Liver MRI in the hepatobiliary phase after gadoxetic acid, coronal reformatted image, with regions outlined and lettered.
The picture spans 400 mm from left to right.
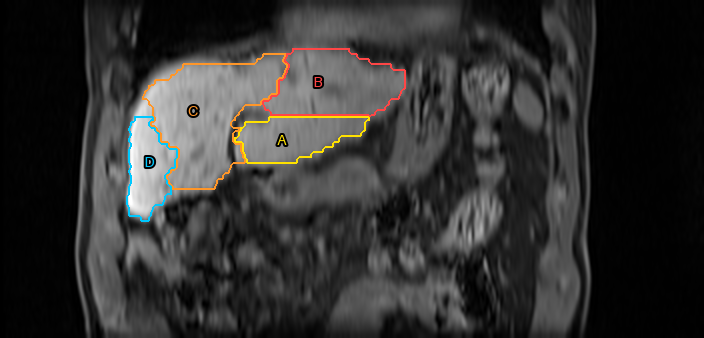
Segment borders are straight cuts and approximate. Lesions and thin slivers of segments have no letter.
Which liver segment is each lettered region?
A: Couinaud segment III
B: Couinaud segment II
C: Couinaud segment IV
D: Couinaud segment V